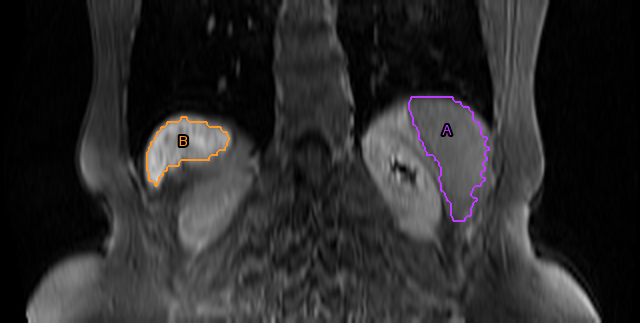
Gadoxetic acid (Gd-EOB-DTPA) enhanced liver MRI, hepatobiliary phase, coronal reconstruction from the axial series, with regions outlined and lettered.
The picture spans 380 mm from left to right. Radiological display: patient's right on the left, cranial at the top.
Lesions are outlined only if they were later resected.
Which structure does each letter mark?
A: spleen
B: liver